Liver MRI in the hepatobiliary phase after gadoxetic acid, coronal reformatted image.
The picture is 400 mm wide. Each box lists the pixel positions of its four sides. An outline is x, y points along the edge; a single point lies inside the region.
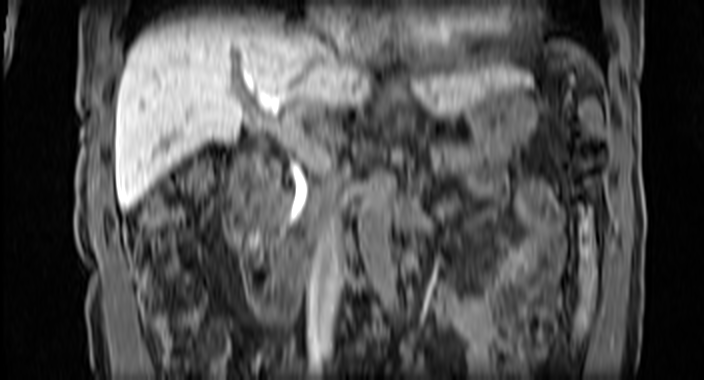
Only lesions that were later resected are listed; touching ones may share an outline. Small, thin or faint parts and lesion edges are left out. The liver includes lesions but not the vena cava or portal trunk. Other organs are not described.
The liver is seen at outline (177, 5) (276, 5) (291, 32) (310, 32) (343, 69) (361, 75) (369, 85) (367, 109) (359, 115) (359, 105) (346, 110) (246, 105) (236, 136) (205, 136) (200, 147) (168, 173) (159, 173) (134, 205) (121, 210) (114, 172) (120, 69) (138, 33) and outline (482, 69) (529, 69) (531, 88) (519, 89) (516, 94) (499, 94) (496, 99) (489, 99) (486, 105) (468, 105) (458, 115) (429, 115) (422, 109) (424, 101) (410, 88) (412, 80) (419, 74) (480, 74). The spleen lies at outline (585, 100) (596, 100) (599, 106) (601, 120) (597, 120) (594, 126) (590, 120) (582, 120) (582, 117) (578, 114) (580, 106) (584, 104).